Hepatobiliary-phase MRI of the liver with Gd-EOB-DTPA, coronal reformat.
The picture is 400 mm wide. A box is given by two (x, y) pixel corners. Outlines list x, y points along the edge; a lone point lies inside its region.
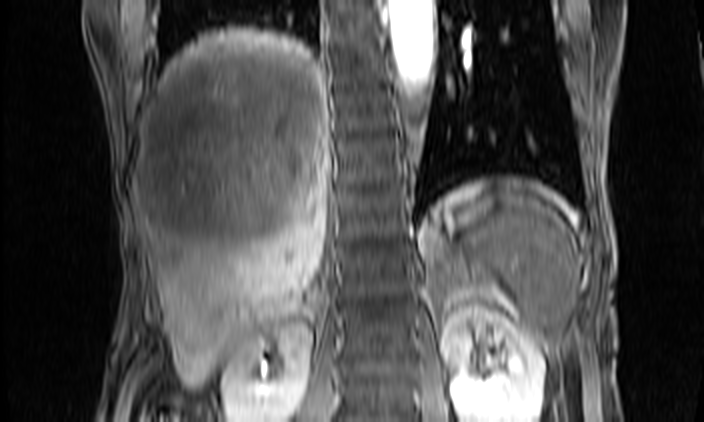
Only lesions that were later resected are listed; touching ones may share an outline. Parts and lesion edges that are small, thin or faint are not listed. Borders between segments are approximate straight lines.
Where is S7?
Outline (225, 26) (262, 26) (265, 32) (286, 32) (319, 64) (331, 167) (325, 175) (327, 214) (323, 257) (316, 274) (150, 272) (134, 199) (134, 175) (148, 112) (164, 69) (176, 54) (197, 37) (222, 32).
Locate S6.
Outline (153, 274) (314, 274) (315, 278) (309, 280) (296, 310) (289, 310) (287, 315) (273, 315) (270, 321) (259, 321) (248, 337) (242, 337) (229, 349) (202, 389) (187, 389) (174, 367) (158, 280) (152, 278).
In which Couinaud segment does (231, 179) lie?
S7.
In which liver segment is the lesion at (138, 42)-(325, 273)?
S7.
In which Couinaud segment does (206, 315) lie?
S6.
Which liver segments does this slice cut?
S6 and S7.